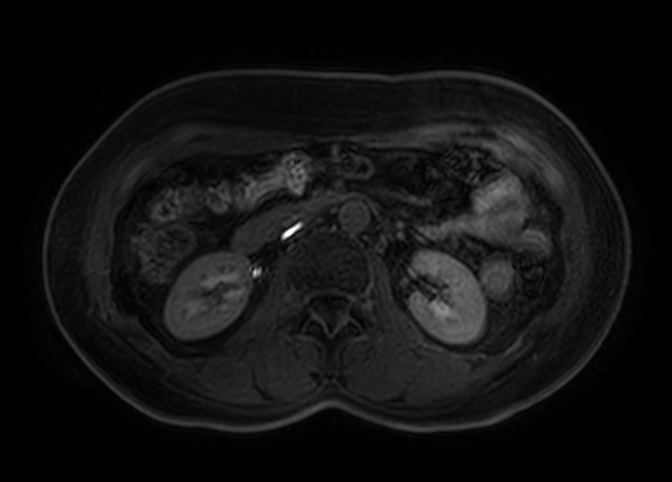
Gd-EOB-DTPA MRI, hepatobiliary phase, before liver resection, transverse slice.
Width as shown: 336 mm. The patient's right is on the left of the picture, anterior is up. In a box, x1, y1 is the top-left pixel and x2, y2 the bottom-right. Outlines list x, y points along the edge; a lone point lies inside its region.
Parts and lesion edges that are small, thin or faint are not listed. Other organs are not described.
{"right paraspinal muscle group": "outline 262,342 309,344 319,364 319,371 309,376 315,387 297,399 264,397 261,401 228,399 200,387 200,372 210,364", "left paraspinal muscle group": "outline 374,338 389,338 422,358 449,356 465,360 471,366 469,383 457,395 436,397 429,403 406,403 403,393 387,401 370,399 356,391 354,380 344,375 344,354 350,344 363,344"}